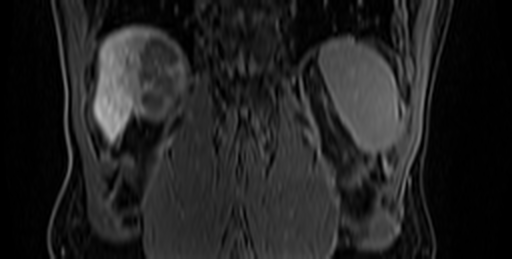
Liver MRI in the hepatobiliary phase after gadoxetic acid, coronal reformat.
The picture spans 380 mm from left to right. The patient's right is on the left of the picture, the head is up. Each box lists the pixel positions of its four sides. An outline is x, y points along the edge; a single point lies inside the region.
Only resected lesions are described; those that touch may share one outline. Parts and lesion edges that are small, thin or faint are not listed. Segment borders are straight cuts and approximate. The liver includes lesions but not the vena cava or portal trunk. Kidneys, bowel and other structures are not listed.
Liver: left=96, top=28, right=189, bottom=145. The spleen occupies left=320, top=36, right=403, bottom=153. The lesion occupies outline (131, 36) (158, 36) (171, 45) (189, 78) (165, 94) (168, 100) (155, 102) (167, 106) (161, 116) (132, 108) (152, 102) (132, 99) (142, 90) (128, 79) (124, 61) (136, 53) (116, 47) (134, 45), lying in S7, partly also S6, 64 mm across on this slice, darker than the surrounding parenchyma.